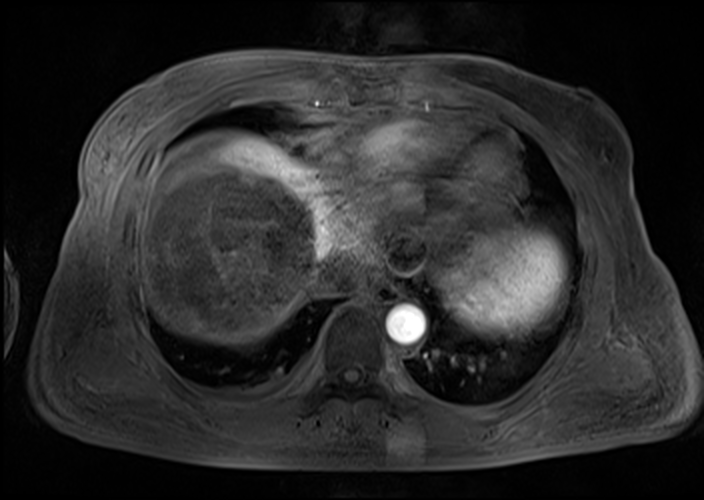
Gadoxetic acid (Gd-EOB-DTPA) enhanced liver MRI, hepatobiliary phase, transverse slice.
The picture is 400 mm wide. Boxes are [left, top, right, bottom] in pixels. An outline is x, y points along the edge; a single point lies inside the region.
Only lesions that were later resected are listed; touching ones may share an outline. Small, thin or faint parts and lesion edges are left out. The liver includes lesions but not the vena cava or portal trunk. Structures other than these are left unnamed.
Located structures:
- Liver: [142, 138, 331, 343] and [446, 236, 563, 333]
- Focal liver lesion: [142, 166, 315, 333]; 104 mm across on this slice; hypointense to the surrounding liver